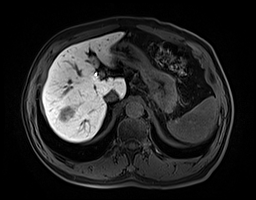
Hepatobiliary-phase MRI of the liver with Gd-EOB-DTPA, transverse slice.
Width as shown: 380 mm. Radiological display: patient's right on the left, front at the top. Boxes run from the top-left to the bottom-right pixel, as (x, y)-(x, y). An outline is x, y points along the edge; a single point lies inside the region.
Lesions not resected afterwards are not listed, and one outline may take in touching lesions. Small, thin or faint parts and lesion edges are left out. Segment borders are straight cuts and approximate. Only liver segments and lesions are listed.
Segment I lies at (118, 84). Segment III is seen at (101, 46). Segment IV lies at (76, 55). Segment VII is seen at (78, 123). Segment VIII: (65, 86). The hepatic lesion occupies (59, 106)-(75, 121), lying in segment VII, measuring 27 mm on this slice, hypointense to the surrounding liver.